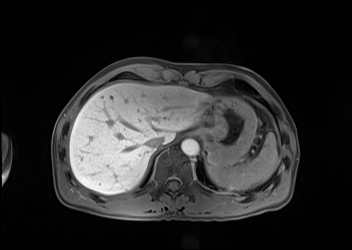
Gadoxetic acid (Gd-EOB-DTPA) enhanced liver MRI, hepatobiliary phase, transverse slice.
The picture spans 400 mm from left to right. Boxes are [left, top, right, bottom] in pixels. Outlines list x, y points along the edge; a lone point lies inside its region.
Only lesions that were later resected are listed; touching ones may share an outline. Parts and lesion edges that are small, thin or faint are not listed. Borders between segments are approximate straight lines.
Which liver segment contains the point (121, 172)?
Segment VII (right posterior section, superior).
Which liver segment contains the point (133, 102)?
Segment IV (left medial section).
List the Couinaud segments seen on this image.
Segments I, II, IV, VII and VIII.